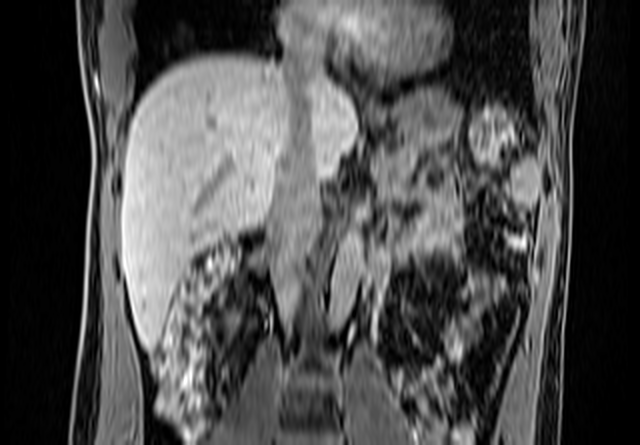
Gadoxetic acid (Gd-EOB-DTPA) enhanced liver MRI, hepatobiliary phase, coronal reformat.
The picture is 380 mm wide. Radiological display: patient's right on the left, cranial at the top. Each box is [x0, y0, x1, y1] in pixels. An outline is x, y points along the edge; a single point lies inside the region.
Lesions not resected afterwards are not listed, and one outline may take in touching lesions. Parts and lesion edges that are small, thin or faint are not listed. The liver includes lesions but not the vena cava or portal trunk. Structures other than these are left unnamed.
{"liver": "outline 214,51 255,56 257,61 270,61 283,72 291,104 285,135 275,153 271,200 263,221 255,221 242,232 220,232 212,242 203,244 175,284 161,337 141,343 122,266 122,188 130,122 140,97 163,71 177,61 212,56 and outline 315,86 340,86 355,102 355,120 359,122 359,130 349,155 339,158 336,176 316,175 312,102 306,94", "spleen": "outline 523,157 532,157 537,163 537,195 532,201 517,201 512,195 512,173"}
No resected lesion lies on this slice.